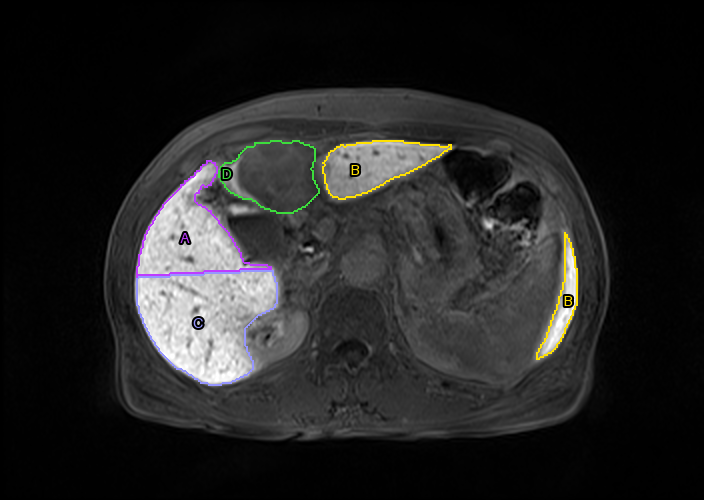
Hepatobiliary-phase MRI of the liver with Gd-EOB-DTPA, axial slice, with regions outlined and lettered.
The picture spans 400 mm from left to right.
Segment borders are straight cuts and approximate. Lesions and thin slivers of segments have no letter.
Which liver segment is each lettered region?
A: Couinaud segment V
B: Couinaud segment III
C: Couinaud segment VI
D: Couinaud segment IV